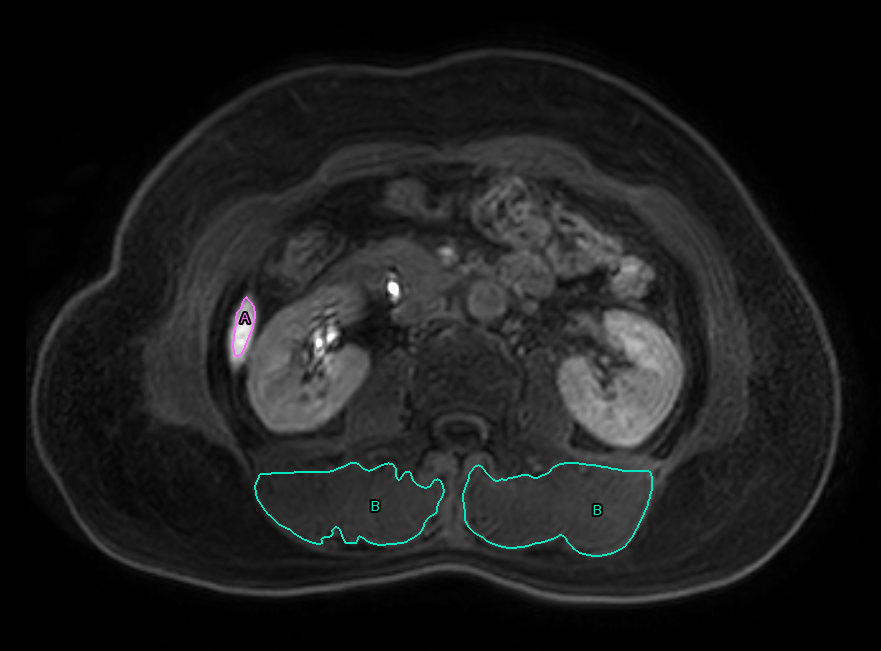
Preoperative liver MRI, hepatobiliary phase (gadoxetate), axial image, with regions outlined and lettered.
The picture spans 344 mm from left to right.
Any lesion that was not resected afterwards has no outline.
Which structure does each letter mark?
A: liver
B: paraspinal muscle group (erector spinae)